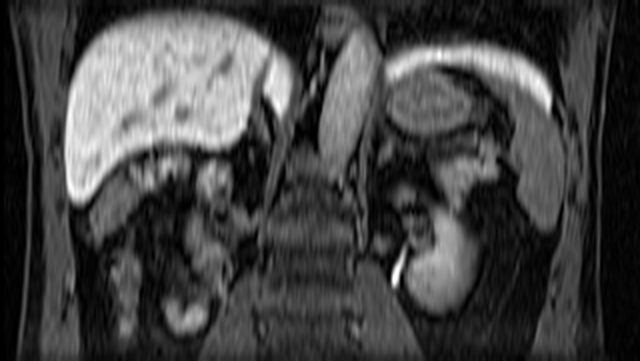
Liver MRI in the hepatobiliary phase after gadoxetic acid, coronal reconstruction from the axial series.
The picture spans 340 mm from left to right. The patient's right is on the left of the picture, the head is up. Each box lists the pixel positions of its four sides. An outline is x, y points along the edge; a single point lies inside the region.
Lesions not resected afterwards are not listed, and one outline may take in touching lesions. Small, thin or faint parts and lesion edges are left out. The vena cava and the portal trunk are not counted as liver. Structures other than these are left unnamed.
Located structures:
- Liver: box left=66, top=11, right=265, bottom=202 and box left=266, top=56, right=291, bottom=112 and outline (417, 45) (496, 45) (499, 51) (522, 56) (543, 80) (547, 100) (541, 101) (532, 86) (521, 84) (518, 78) (507, 78) (504, 72) (487, 72) (484, 67) (461, 67) (458, 61) (439, 61) (436, 67) (415, 67) (412, 72) (401, 72) (398, 78) (393, 78) (388, 71) (390, 63) (405, 51) (414, 51)
- Spleen: outline (481, 73) (514, 73) (513, 88) (526, 90) (555, 125) (563, 184) (550, 230) (540, 229) (518, 190) (522, 170) (514, 150) (516, 119) (510, 111) (510, 97) (501, 95)